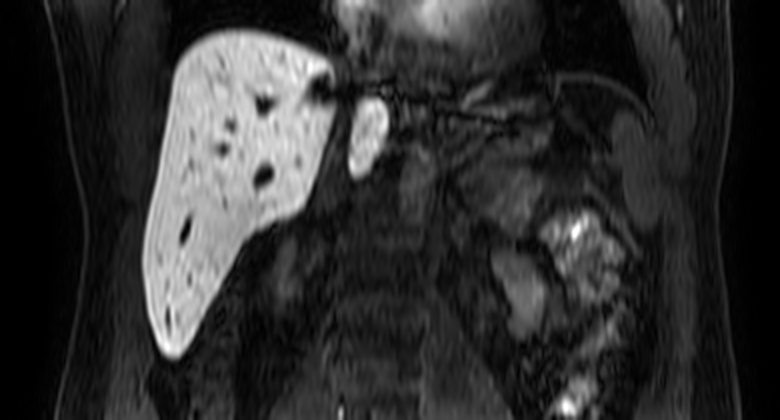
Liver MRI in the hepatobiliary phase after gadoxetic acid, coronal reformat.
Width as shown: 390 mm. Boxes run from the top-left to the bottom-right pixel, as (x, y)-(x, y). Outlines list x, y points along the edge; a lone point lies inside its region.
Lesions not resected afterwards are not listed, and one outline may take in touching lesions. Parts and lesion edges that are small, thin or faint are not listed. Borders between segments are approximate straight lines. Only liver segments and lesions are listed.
S1: (364, 147). S5 lies at (199, 217). S8 is seen at (237, 99).
No resected lesion lies on this slice.